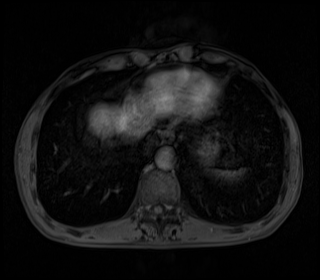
Gd-EOB-DTPA MRI, hepatobiliary phase, before liver resection, transverse slice.
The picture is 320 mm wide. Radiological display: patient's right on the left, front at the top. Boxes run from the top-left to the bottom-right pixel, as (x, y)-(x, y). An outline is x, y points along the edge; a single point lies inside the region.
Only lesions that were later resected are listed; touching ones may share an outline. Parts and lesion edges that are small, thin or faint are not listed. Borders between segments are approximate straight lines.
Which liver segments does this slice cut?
Segment VIII.
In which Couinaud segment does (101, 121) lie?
Segment VIII (right anterior section, superior).